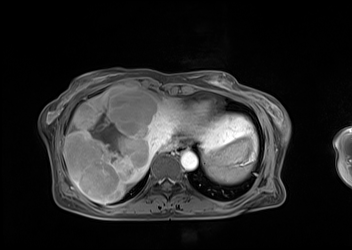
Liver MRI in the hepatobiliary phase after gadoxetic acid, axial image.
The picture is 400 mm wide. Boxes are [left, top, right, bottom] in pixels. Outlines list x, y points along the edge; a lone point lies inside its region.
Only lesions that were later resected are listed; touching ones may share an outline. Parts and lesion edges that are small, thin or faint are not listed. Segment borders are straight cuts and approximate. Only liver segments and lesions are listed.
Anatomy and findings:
- Segment 2: [200, 113, 253, 153]
- Segment 4: outline 162,102 173,102 179,107 182,112 179,122 172,130 171,133 167,122
- Segment 7: outline 68,129 152,157 145,174 116,201 106,204 100,204 93,201 84,195 69,178 68,169 63,155 63,146
- Segment 8: outline 124,84 130,84 140,88 157,101 161,102 170,132 170,138 166,142 166,144 163,144 155,152 153,156 68,128 77,109 83,103 101,94 111,86
- Hepatic lesion: [65, 86, 158, 198]; located in segments 7 and 8; measuring 135 mm on this slice; hypointense to the surrounding liver